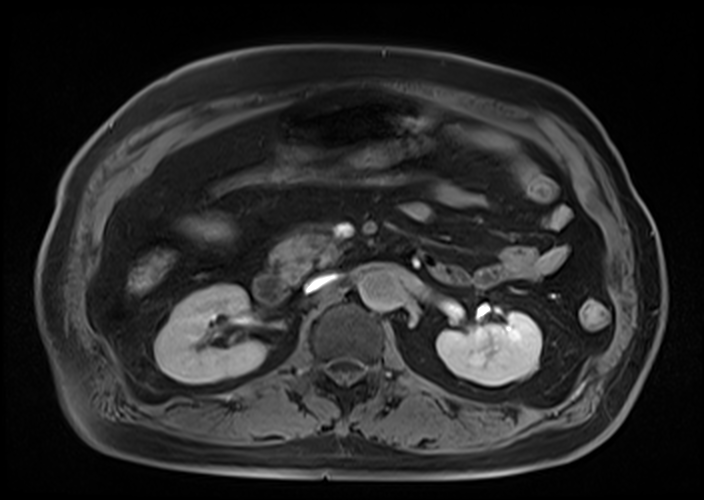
Gd-EOB-DTPA MRI, hepatobiliary phase, before liver resection, axial slice.
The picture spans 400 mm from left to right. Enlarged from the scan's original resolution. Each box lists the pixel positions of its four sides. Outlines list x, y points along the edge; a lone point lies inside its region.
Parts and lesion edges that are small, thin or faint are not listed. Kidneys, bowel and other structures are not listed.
{"right paraspinal musculature": "outline (262, 392) (281, 392) (300, 412) (306, 396) (319, 398) (335, 408) (337, 417) (307, 437) (282, 439) (270, 433) (253, 441) (216, 441) (184, 433) (168, 421) (174, 410) (239, 412)", "left paraspinal musculature": "outline (408, 396) (431, 400) (452, 420) (462, 412) (499, 414) (513, 422) (513, 431) (499, 441) (463, 449) (430, 447) (433, 437) (402, 449) (375, 437) (364, 439) (352, 423) (356, 406) (379, 400) (379, 413) (385, 416)"}